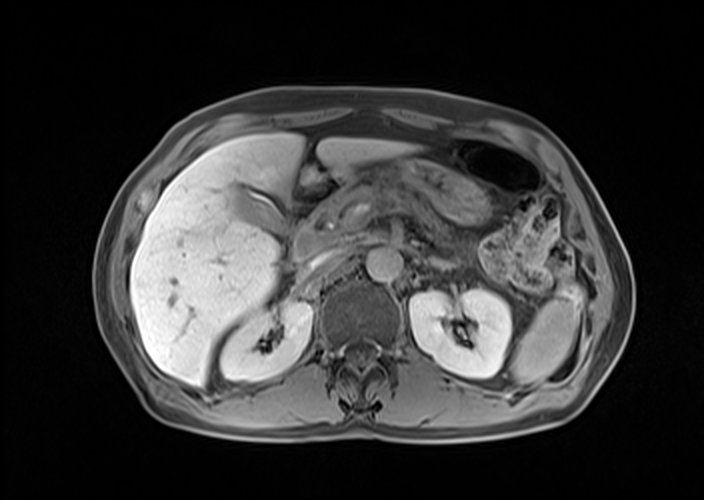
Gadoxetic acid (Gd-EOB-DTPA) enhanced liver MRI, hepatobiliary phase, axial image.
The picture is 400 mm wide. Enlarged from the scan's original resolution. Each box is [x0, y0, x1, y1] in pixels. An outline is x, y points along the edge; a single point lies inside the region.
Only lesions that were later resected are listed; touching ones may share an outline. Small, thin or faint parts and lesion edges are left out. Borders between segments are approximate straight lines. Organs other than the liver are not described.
S3: (339, 153). S4 is seen at (268, 161). S5 lies at (196, 253). S6 is seen at (180, 346).
No lesion that was later resected is cut by this slice.